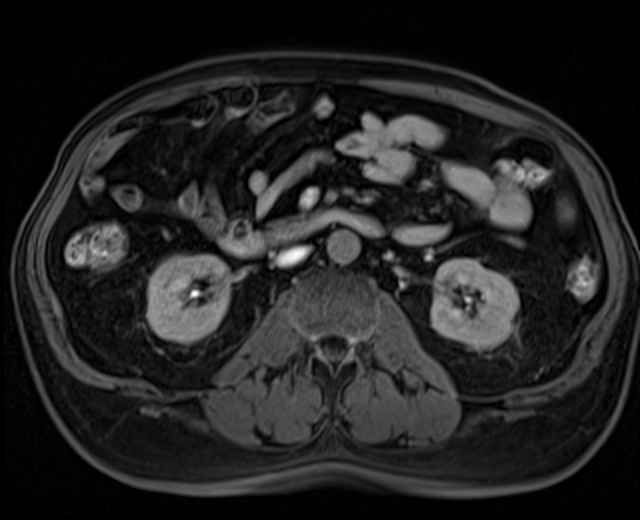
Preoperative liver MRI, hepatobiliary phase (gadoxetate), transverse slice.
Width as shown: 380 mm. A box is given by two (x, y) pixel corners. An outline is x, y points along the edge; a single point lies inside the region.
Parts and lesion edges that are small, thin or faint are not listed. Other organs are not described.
The right paraspinal musculature occupies outline (308, 372) (323, 409) (307, 439) (284, 443) (275, 433) (258, 429) (257, 445) (238, 441) (220, 431) (204, 409) (208, 394) (235, 390) (246, 380) (263, 378) (269, 384) (289, 374) (293, 382). Left paraspinal musculature: outline (382, 374) (389, 374) (408, 400) (420, 392) (453, 400) (459, 412) (453, 433) (425, 449) (408, 445) (405, 435) (390, 435) (381, 443) (356, 439) (354, 424) (346, 417) (346, 392) (358, 378) (375, 380).